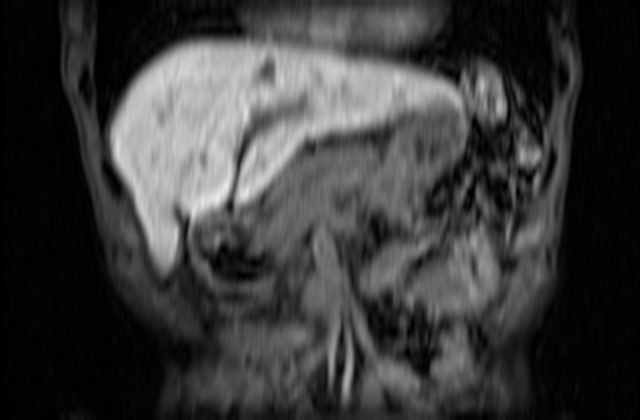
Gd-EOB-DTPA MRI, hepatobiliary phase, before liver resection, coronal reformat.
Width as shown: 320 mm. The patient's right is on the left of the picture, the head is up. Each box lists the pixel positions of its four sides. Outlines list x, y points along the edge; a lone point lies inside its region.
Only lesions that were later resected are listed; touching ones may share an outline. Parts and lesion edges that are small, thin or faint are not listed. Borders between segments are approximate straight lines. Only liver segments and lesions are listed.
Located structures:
- Couinaud segment II: left=268, top=42, right=465, bottom=112
- Couinaud segment III: outline (267, 111) (390, 112) (391, 117) (382, 125) (325, 132) (312, 146) (301, 146) (262, 195) (237, 209) (238, 169) (246, 159) (246, 147) (262, 131)
- Couinaud segment IV: outline (189, 42) (270, 42) (275, 50) (269, 103) (261, 120) (261, 131) (250, 146) (241, 146) (233, 155) (231, 194) (210, 216) (185, 216) (180, 201) (188, 152) (182, 145) (182, 120) (186, 117) (192, 68) (188, 61)
- Couinaud segment V: left=110, top=140, right=187, bottom=279
- Couinaud segment VIII: left=108, top=42, right=191, bottom=139
No lesion that was later resected is cut by this slice.